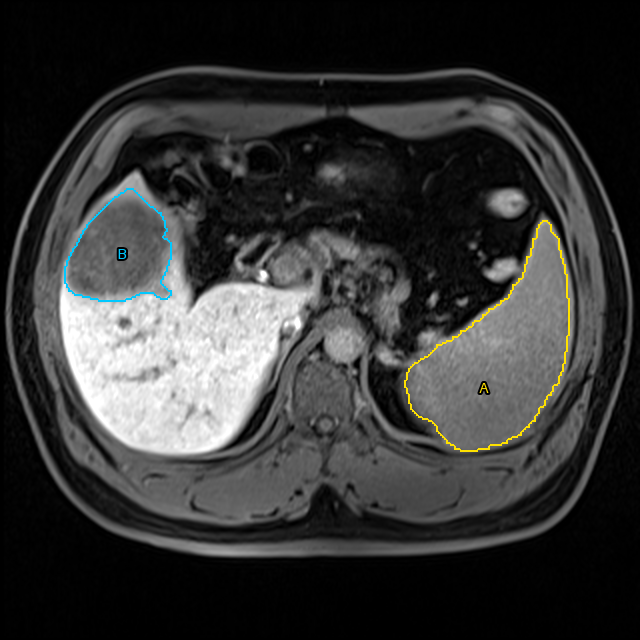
Gd-EOB-DTPA MRI, hepatobiliary phase, before liver resection, transverse slice, with lettered outlines.
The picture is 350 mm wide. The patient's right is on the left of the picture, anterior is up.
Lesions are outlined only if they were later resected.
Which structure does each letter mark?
A: spleen
B: focal liver lesion (later resected)